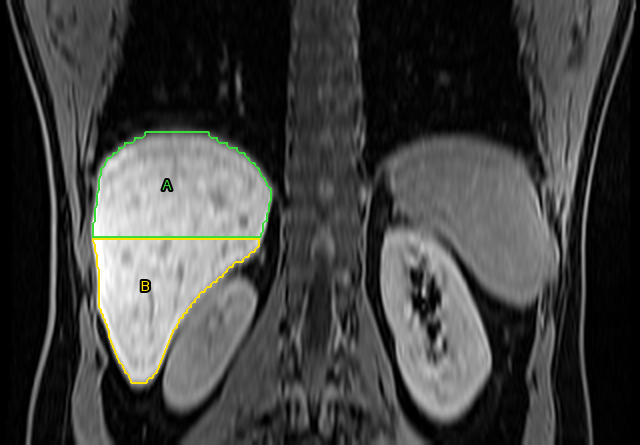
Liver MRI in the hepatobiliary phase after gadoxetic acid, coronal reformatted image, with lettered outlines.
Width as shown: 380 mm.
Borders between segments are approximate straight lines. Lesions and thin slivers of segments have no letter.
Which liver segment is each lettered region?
A: segment VII
B: segment VI